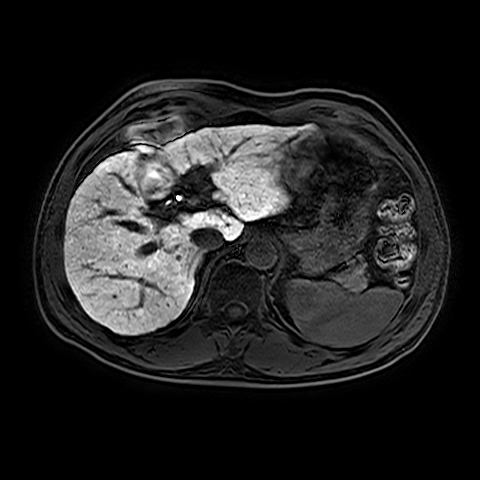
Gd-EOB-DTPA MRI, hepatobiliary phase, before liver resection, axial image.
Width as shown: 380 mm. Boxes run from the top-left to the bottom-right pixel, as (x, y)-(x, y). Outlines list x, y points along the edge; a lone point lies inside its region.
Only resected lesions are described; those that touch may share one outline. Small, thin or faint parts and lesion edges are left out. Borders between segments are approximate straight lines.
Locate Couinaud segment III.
Outline (252, 124) (300, 128) (273, 150) (278, 171) (277, 183) (286, 197) (286, 202) (275, 212) (251, 220) (242, 220) (225, 200) (217, 196) (219, 188) (212, 176) (215, 167) (211, 163) (201, 162) (193, 133) (204, 128).
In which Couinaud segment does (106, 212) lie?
Couinaud segment V.
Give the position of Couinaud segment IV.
Outline (190, 134) (200, 162) (192, 164) (184, 172) (178, 172) (165, 159) (163, 150) (168, 144).
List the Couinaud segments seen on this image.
Couinaud segments I, III, IV, V and VI.
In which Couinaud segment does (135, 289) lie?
Couinaud segment VI.
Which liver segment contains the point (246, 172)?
Couinaud segment III.